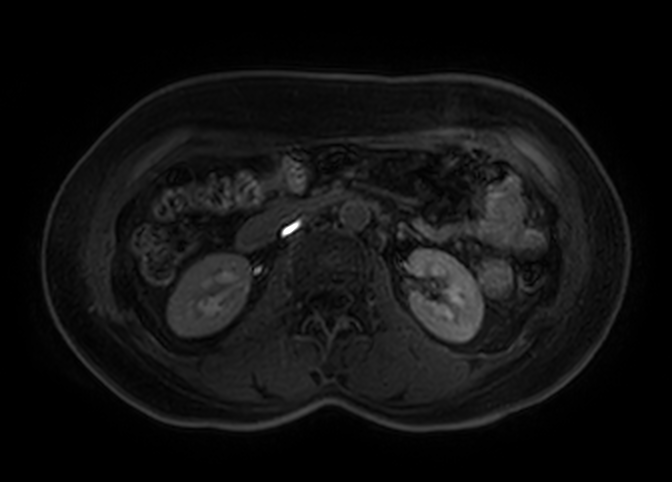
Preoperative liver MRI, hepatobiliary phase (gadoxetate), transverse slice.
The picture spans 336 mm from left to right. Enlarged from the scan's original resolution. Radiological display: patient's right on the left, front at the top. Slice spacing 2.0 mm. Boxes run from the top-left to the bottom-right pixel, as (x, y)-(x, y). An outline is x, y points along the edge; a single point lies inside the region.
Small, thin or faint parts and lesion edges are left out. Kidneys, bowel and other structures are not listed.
The right paraspinal muscle group is seen at outline (266, 342) (311, 342) (323, 350) (321, 367) (309, 374) (313, 387) (287, 399) (273, 393) (264, 393) (263, 399) (242, 399) (218, 393) (202, 381) (202, 364) (210, 354) (223, 356). The left paraspinal muscle group lies at outline (376, 332) (399, 334) (404, 340) (409, 338) (450, 358) (463, 360) (469, 366) (469, 377) (457, 391) (405, 405) (401, 391) (391, 399) (362, 397) (354, 391) (354, 380) (344, 373) (344, 364) (352, 348) (364, 344) (369, 348).